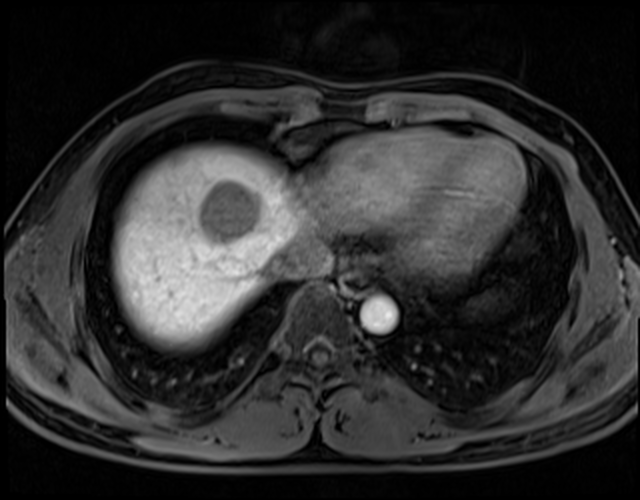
Liver MRI in the hepatobiliary phase after gadoxetic acid, axial slice.
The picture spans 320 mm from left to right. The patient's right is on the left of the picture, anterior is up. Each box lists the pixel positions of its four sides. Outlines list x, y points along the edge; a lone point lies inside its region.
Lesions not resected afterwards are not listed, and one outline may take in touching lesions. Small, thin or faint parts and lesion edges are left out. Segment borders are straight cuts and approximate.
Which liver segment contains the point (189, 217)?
Segment VIII (right anterior section, superior).
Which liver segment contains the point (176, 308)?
Segment VII (right posterior section, superior).
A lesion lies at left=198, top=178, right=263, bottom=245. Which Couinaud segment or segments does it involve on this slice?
Segment VIII.
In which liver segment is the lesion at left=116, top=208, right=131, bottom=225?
Segment VIII.
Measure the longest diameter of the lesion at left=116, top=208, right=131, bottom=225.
About 9 mm.
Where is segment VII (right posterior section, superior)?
Outline (246, 274) (259, 276) (257, 287) (217, 327) (193, 341) (168, 341) (144, 329) (132, 315) (120, 281).
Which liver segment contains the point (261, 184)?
Segment IV (left medial section).
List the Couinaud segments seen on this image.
Segments IV, VII and VIII.